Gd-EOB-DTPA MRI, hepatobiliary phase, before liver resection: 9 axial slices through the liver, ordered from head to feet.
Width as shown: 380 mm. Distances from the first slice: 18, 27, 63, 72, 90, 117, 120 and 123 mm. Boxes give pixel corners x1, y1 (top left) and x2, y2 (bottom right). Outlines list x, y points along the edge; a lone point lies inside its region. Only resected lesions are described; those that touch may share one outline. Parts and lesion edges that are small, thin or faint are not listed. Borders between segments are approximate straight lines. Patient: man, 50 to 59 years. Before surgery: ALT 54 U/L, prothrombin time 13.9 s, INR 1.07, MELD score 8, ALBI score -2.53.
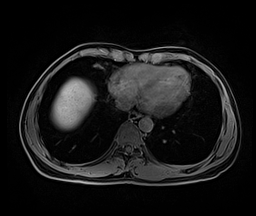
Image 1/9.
Cuts segments VII and VIII.
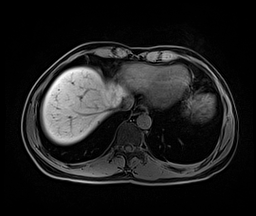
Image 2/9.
Cuts segments II, IV, VII and VIII.
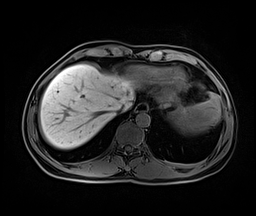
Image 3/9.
Cuts segments I, II, IV, VII and VIII.
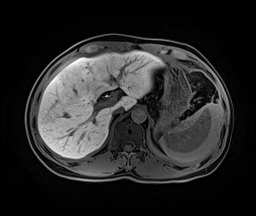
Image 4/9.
Cuts segments I, III, IV, V and VI.
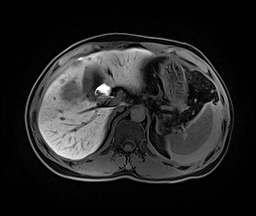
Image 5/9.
Cuts segments III, IV, V and VI. Hepatic lesion at x1=60 y1=79 x2=64 y2=83 and x1=61 y1=80 x2=80 y2=103, located in segment V, longest diameter 37 mm here (largest piece), hypointense relative to the liver.
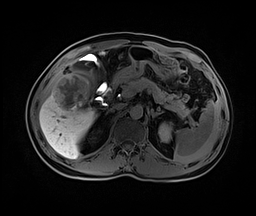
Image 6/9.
Cuts segments V and VI. Hepatic lesion at x1=52 y1=75 x2=90 y2=110, lying in segment V, measuring 59 mm on this slice.
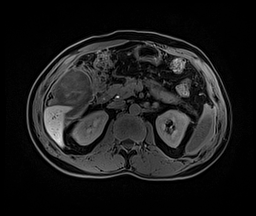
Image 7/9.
Cuts segments V and VI. Hepatic lesion at x1=48 y1=69 x2=90 y2=105, lying in segment V, measuring 73 mm on this slice, darker than the surrounding parenchyma.
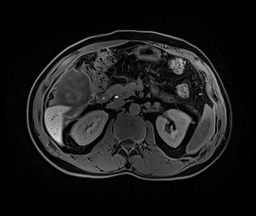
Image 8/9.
Cuts segments V and VI. Hepatic lesion at x1=49 y1=70 x2=91 y2=106, located in segment V, measuring 70 mm on this slice, hypointense to the surrounding liver.
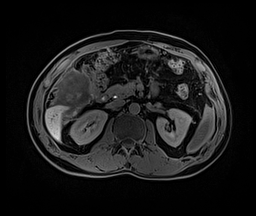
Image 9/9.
Cuts segments V and VI. Hepatic lesion at x1=52 y1=70 x2=90 y2=105, in segment V, longest diameter 64 mm here, darker than the surrounding parenchyma.
Summary: hepatic lesion in segment V, up to 73 mm across; later resected. Histology of the resected specimen: hepatocellular carcinoma. Pathology of the surrounding liver: hepatitis.
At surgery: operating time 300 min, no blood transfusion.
Outcome: no grade B/C post-hepatectomy liver failure.